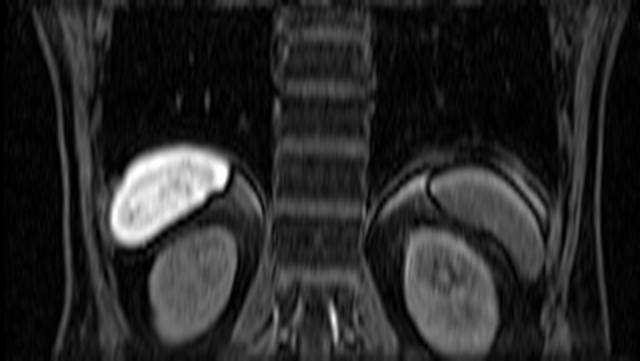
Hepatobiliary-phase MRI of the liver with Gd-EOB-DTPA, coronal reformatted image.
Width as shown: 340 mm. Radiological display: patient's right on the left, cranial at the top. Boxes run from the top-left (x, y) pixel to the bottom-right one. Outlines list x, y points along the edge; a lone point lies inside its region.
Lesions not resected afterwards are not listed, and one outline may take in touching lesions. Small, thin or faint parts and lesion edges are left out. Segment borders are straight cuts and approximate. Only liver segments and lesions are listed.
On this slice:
- Segment VI: (108, 158) to (231, 253)
- Segment VII: (142, 147) to (221, 157)
No resected lesion lies on this slice.